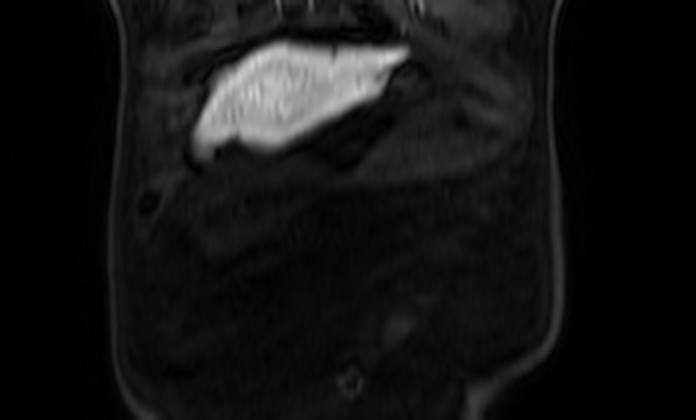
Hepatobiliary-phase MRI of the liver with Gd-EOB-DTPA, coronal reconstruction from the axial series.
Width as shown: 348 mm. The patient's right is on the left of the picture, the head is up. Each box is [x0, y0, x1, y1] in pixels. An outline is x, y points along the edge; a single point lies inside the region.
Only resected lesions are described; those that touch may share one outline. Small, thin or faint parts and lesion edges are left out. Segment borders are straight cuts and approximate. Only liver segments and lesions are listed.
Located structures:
- S2: outline 275,40 295,44 360,40 409,50 392,71 383,73 383,86 373,98 361,99 350,111 231,115 232,68 238,68 245,56 260,52 259,44
- S3: outline 234,116 333,116 333,118 325,119 318,127 307,131 304,135 297,135 294,143 287,143 284,147 255,147 252,143 242,142 238,129 232,122
- S4: outline 225,68 231,68 233,90 227,110 233,116 231,122 237,131 220,143 195,143 194,137 200,130 198,113 212,102 206,98 210,94 206,89 222,82 212,77 224,76